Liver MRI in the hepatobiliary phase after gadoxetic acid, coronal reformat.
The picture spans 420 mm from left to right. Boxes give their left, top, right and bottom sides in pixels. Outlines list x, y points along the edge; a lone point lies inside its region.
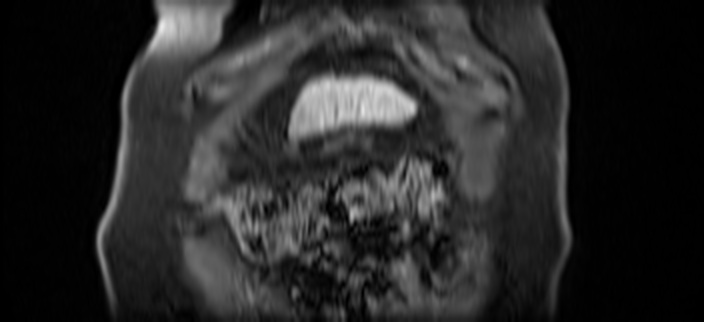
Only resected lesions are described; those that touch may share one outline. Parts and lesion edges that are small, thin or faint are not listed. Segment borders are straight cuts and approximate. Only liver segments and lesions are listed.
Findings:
- Segment II (left lateral section, superior): outline (315, 75) (382, 75) (393, 86) (401, 86) (401, 94) (415, 101) (419, 109) (410, 120) (293, 120) (292, 106) (296, 104) (302, 86) (308, 86)
- Segment III (left lateral section, inferior): outline (291, 120) (403, 121) (403, 124) (389, 125) (386, 130) (329, 130) (326, 135) (307, 135) (304, 140) (291, 145) (288, 134)
No lesion that was later resected is cut by this slice.